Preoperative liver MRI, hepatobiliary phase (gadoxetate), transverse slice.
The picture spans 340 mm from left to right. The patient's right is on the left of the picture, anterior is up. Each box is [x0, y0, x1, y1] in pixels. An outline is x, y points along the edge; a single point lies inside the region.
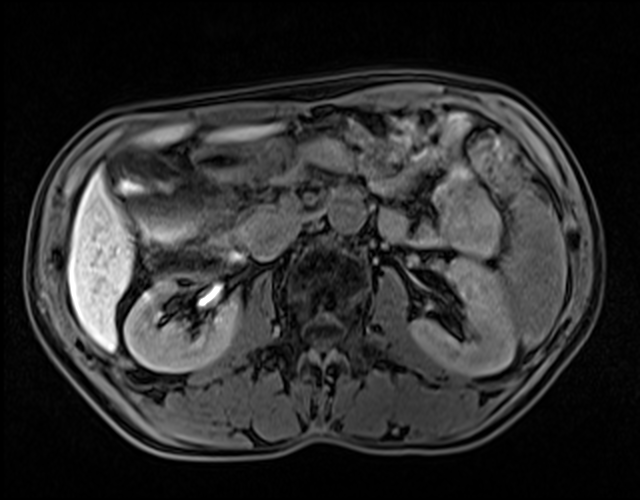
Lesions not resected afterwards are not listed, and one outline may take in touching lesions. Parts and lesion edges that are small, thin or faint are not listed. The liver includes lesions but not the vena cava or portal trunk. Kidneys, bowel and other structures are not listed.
{"liver": "outline 100,164 105,166 105,189 121,214 131,244 129,279 113,314 117,347 111,353 82,325 70,291 74,224 84,192 and outline 276,120 283,120 285,125 271,135 254,137 253,139 214,139 213,141 206,139 210,132 220,128 229,128 240,124 257,124 258,122 275,122", "spleen": "outline 526,192 541,202 553,220 561,258 559,305 555,306 555,315 543,335 529,345 522,343 518,308 504,269 520,219 520,198", "right paraspinal muscle group (erector spinae)": "outline 276,372 284,392 304,376 309,386 309,409 287,437 268,439 255,429 234,429 229,437 194,437 176,433 168,425 164,412 172,392 225,388 244,374 249,374 255,386 258,376", "left paraspinal muscle group (erector spinae)": "outline 376,368 391,376 394,388 400,376 411,376 432,392 473,386 479,392 475,421 465,429 417,441 408,441 410,428 393,419 373,435 348,431 330,407 338,380 349,374 365,384"}
This slice passes through no resected lesion.